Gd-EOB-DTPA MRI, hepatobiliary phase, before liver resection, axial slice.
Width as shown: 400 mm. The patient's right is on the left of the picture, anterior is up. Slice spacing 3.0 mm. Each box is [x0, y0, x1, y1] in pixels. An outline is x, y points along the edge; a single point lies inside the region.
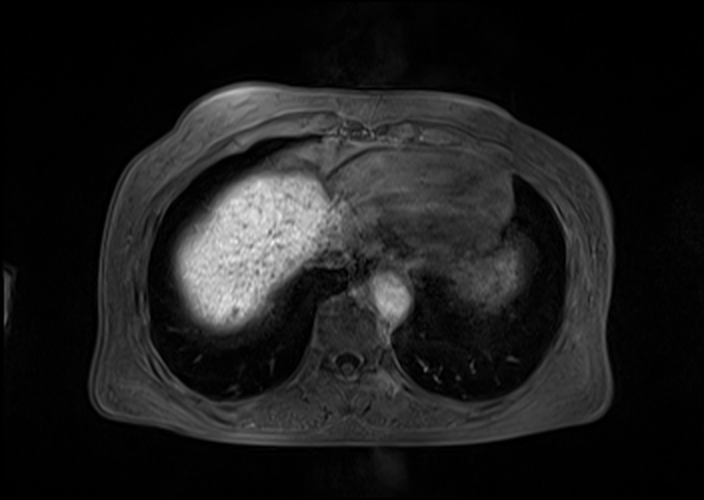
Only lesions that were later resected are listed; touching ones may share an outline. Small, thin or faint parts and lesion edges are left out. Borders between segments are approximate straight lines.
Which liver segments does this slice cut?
Segments 4, 7 and 8.
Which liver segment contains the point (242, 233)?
Segment 8.
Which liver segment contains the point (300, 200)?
Segment 4.
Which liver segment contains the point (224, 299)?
Segment 7.